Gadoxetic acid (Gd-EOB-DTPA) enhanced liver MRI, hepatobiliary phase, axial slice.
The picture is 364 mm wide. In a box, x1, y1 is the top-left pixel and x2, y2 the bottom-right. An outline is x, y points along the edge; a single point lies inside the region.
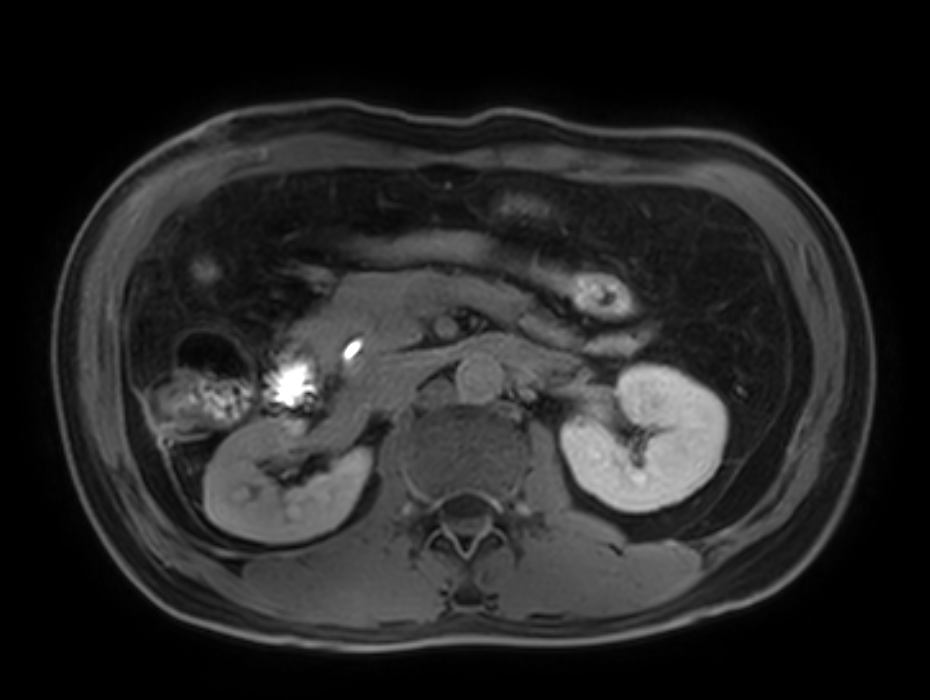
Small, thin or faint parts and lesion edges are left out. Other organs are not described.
On this slice:
- Right paraspinal musculature: x1=243 y1=521 x2=460 y2=621
- Left paraspinal musculature: x1=476 y1=528 x2=695 y2=618